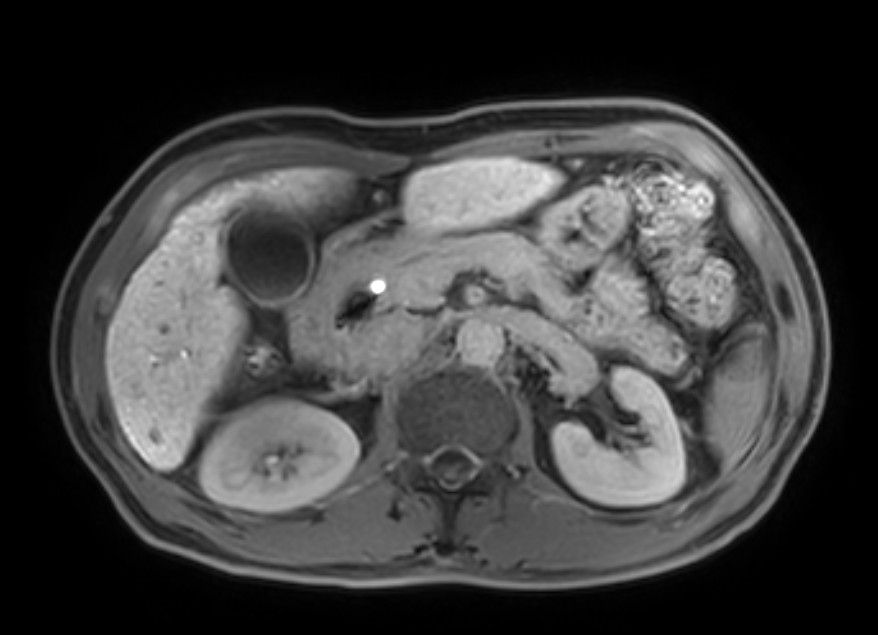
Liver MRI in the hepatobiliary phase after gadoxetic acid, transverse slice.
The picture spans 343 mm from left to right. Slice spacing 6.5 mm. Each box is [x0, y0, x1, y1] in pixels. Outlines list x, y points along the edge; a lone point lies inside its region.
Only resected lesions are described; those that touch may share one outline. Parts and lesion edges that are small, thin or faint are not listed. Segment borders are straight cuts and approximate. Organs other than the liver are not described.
Segment III lies at (479, 191). Segment IV lies at (304, 190). Segment V lies at (172, 292). Segment VI lies at (157, 383).
No lesion that was later resected is cut by this slice.